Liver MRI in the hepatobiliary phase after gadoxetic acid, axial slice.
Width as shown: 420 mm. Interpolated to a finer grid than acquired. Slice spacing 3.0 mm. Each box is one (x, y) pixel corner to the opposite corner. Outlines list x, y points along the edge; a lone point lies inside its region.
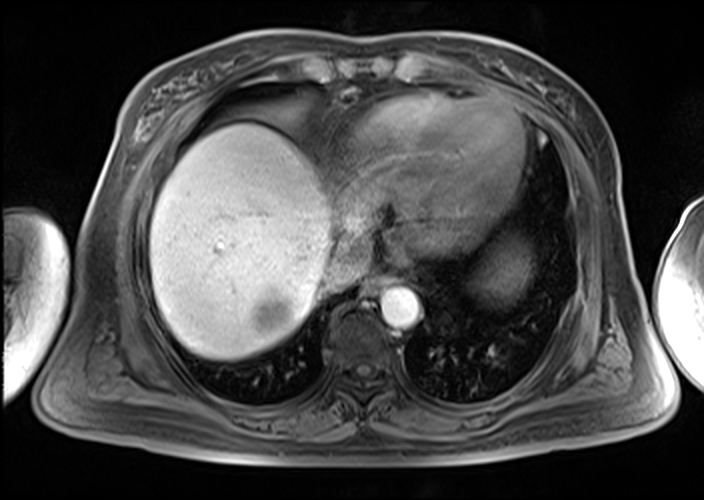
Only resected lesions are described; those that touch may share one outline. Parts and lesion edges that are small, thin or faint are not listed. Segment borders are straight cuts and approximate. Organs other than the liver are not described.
Segment IV lies at (247, 162). Segment VII lies at (228, 327). Segment VIII lies at (205, 248). The liver lesion is seen at (254, 296) to (293, 331), in segment VII, 24 mm across on this slice, darker than the surrounding parenchyma.